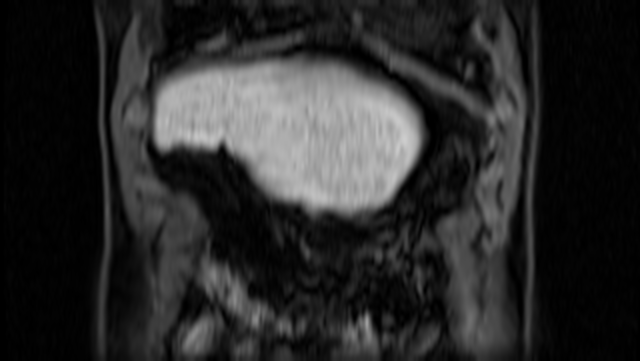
Preoperative liver MRI, hepatobiliary phase (gadoxetate), coronal reformatted image.
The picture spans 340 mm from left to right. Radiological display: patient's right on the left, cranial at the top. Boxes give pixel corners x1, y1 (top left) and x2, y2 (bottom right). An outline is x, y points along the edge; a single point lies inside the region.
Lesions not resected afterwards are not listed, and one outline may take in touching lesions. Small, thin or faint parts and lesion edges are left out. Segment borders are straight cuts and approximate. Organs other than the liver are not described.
{"segment II (left lateral section, superior)": "outline 315,62 332,62 335,68 348,68 359,79 368,79 371,85 380,85 383,90 390,90 391,94 283,95 282,91 288,88 299,67 312,68", "segment III (left lateral section, inferior)": "outline 281,95 392,95 405,102 417,125 419,145 391,195 376,208 339,213 336,208 313,208 310,202 269,191 246,159 232,150 228,131", "segment IV (left medial section)": "outline 251,62 298,62 299,66 280,95 229,129 218,146 183,146 180,141 164,150 158,145 156,102 169,79 198,73 201,68 248,68"}
No lesion that was later resected is cut by this slice.